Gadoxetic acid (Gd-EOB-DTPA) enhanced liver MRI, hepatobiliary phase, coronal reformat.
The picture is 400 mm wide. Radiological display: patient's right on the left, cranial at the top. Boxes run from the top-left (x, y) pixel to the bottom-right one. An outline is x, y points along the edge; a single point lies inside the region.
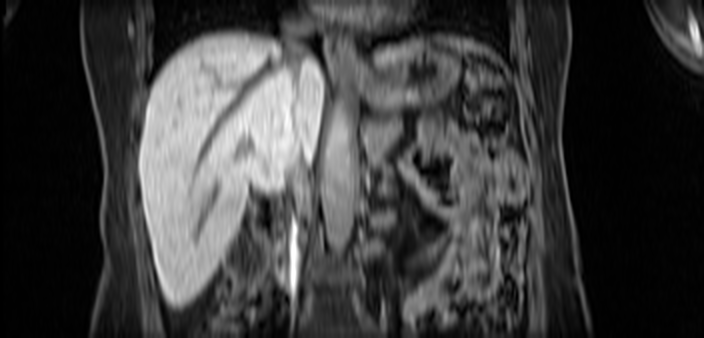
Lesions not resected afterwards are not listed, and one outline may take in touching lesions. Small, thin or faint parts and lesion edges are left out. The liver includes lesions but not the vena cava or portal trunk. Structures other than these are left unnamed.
The liver lies at (138, 32) to (323, 311).
No lesion that was later resected is cut by this slice.